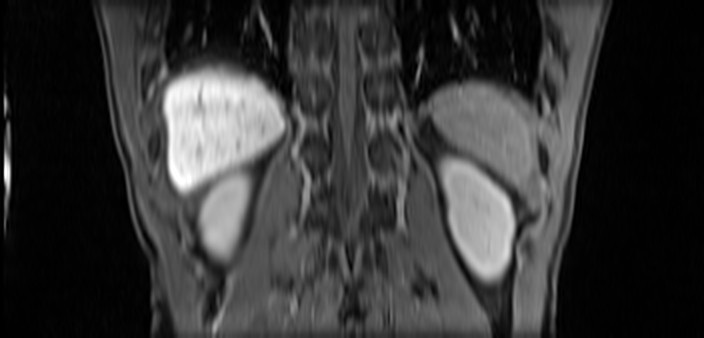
Preoperative liver MRI, hepatobiliary phase (gadoxetate), coronal reformatted image.
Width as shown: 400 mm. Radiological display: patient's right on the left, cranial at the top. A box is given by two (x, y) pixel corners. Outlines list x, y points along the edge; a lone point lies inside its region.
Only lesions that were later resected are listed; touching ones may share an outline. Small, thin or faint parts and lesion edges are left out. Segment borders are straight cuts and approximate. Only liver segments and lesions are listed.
Segment VI (right posterior section, inferior): outline (165, 116) (282, 116) (285, 125) (260, 152) (253, 152) (251, 157) (243, 157) (240, 163) (213, 173) (210, 179) (204, 179) (187, 194) (178, 194) (168, 167). Segment VII (right posterior section, superior) lies at outline (203, 69) (214, 69) (217, 74) (246, 74) (249, 79) (258, 79) (267, 93) (279, 101) (279, 115) (166, 115) (164, 91) (172, 80) (180, 79) (183, 74) (200, 74).
No resected lesion lies on this slice.